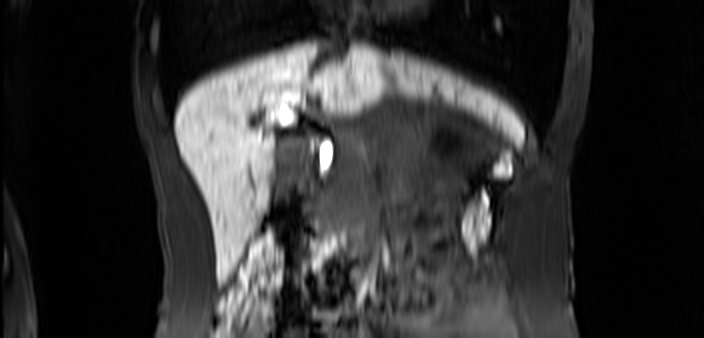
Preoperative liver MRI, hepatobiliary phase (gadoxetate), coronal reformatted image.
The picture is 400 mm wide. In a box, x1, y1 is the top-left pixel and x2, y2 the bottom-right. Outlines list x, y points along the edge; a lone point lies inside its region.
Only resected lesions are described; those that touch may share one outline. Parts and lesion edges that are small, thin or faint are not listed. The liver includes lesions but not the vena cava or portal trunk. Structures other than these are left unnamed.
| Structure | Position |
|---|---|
| liver | outline 293,42 366,42 375,53 442,63 502,95 525,117 521,146 448,99 410,94 381,94 358,115 331,120 313,95 298,115 265,115 263,125 277,133 269,209 219,279 212,217 176,141 176,107 188,85 223,63 |
No resected lesion lies on this slice.